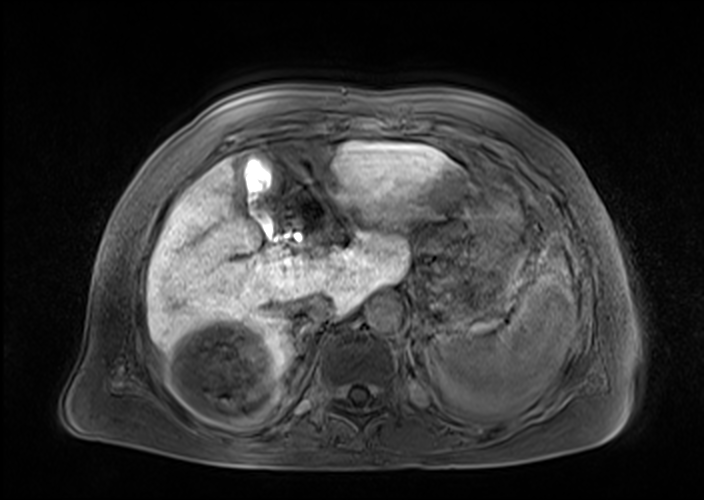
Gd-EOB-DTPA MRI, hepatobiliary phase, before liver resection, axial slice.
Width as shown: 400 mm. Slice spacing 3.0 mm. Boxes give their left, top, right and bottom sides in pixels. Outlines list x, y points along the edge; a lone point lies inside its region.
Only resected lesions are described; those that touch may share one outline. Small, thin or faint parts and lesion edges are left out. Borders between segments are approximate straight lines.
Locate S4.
Outline (226, 158) (233, 166) (233, 175) (231, 176) (231, 191) (228, 191) (225, 187) (218, 185) (206, 175) (216, 164) (219, 164).
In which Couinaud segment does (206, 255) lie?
S5.
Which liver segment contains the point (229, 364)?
S6.
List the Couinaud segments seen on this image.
S1, S3, S4, S5 and S6.
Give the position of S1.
Outline (358, 230) (401, 236) (409, 246) (409, 271) (401, 283) (374, 289) (349, 313) (338, 315) (325, 289) (310, 291) (310, 270) (314, 260) (349, 244).
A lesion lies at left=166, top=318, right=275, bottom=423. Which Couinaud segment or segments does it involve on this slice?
S6.
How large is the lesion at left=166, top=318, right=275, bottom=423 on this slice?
About 66 mm.
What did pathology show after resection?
Hepatocellular carcinoma following transcatheter arterial chemoembolization treatment.